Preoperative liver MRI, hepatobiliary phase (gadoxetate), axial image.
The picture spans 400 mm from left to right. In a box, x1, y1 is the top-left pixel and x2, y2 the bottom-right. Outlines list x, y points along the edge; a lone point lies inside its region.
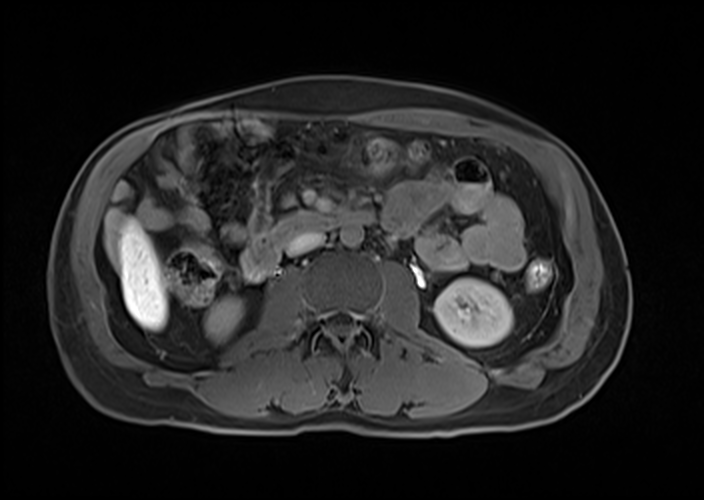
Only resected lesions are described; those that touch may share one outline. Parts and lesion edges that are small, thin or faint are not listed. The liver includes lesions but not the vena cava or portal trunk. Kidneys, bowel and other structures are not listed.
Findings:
- Liver: x1=120 y1=218 x2=167 y2=329
- Right back muscle group (paraspinal): x1=198 y1=350 x2=337 y2=419
- Left back muscle group (paraspinal): x1=352 y1=346 x2=487 y2=419